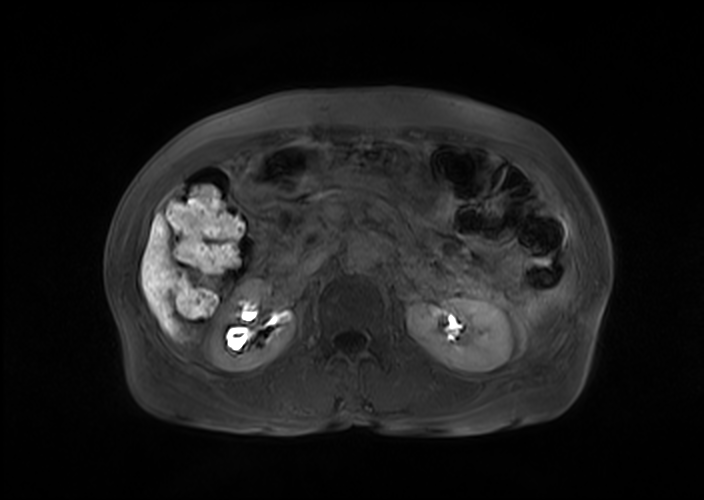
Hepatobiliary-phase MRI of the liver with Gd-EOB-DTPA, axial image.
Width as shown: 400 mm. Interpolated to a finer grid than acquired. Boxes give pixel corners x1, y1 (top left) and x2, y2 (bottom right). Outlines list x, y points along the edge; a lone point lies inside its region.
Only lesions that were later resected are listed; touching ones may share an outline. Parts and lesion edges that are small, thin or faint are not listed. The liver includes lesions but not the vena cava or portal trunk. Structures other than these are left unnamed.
The liver lies at outline 160,212 167,226 167,263 173,274 173,283 167,290 167,295 171,311 181,324 177,335 166,335 142,287 142,258 148,245 152,222. The right paraspinal muscle group (erector spinae) lies at (306, 388). Left paraspinal muscle group (erector spinae): (411, 388).
No resected lesion lies on this slice.